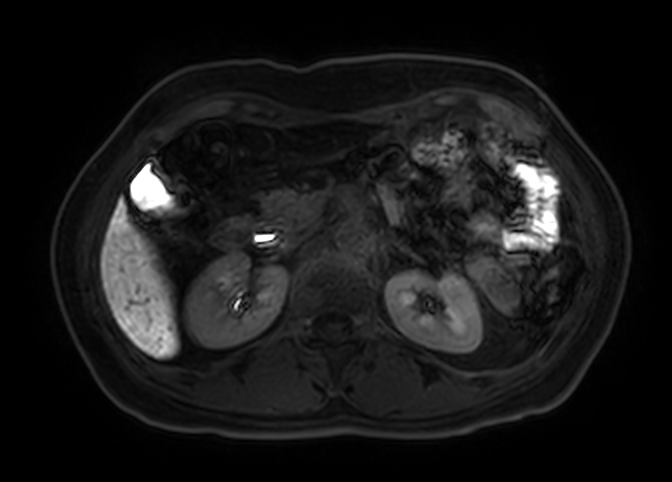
Preoperative liver MRI, hepatobiliary phase (gadoxetate), axial slice.
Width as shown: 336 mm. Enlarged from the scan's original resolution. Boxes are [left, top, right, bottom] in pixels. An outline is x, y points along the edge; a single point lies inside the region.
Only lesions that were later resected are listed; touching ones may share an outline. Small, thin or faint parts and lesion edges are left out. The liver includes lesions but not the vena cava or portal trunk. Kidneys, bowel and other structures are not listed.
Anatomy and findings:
- Liver: outline 120,198 125,200 125,213 141,228 157,254 159,281 167,294 175,336 175,349 169,355 148,353 124,331 104,287 102,248
No resected lesion lies on this slice.